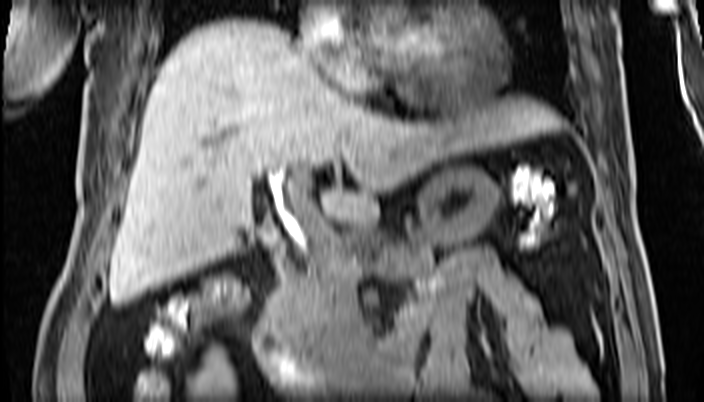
Gadoxetic acid (Gd-EOB-DTPA) enhanced liver MRI, hepatobiliary phase, coronal reconstruction from the axial series.
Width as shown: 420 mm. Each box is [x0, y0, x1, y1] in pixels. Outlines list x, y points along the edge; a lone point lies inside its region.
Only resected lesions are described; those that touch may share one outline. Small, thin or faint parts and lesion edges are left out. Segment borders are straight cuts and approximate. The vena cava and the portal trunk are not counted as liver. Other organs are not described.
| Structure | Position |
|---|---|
| liver | outline 209,25 278,30 324,90 381,126 401,126 403,131 482,126 490,111 524,101 553,111 561,124 508,145 457,150 421,165 388,190 363,185 346,160 285,165 251,175 251,219 239,227 234,250 187,275 149,285 122,306 111,306 110,262 148,101 162,66 182,41 and box [320, 176, 379, 220] |